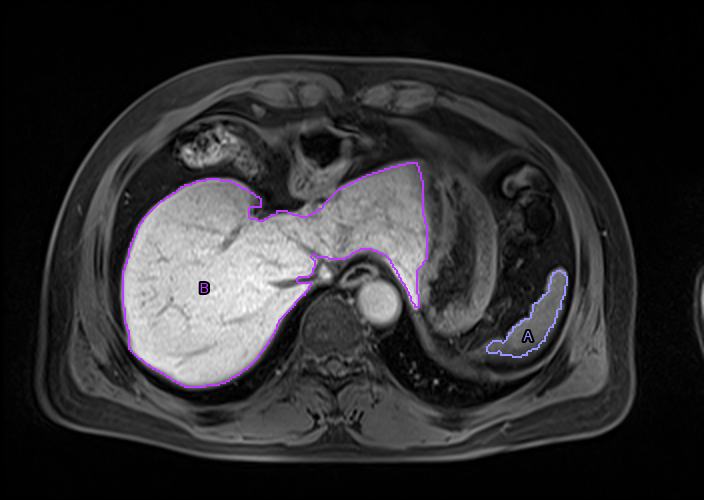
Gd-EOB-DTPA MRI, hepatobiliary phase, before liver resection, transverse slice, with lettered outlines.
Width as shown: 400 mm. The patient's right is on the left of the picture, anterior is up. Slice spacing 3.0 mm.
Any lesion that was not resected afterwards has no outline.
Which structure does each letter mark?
A: spleen
B: liver